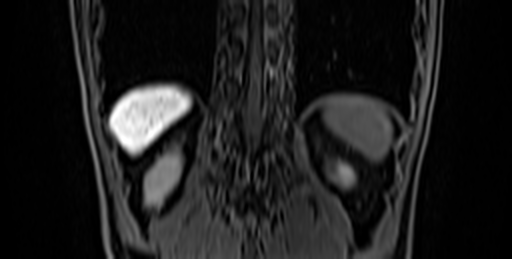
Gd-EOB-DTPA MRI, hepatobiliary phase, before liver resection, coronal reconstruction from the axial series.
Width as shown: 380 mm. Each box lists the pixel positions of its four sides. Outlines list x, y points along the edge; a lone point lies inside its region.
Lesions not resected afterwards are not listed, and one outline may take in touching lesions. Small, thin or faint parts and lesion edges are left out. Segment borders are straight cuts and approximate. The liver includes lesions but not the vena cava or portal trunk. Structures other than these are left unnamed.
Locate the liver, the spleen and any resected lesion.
The liver is seen at outline (157, 85) (172, 85) (175, 89) (180, 89) (189, 112) (185, 116) (175, 116) (165, 132) (158, 133) (155, 140) (150, 141) (148, 145) (142, 145) (140, 149) (125, 149) (120, 144) (120, 138) (114, 136) (108, 118) (118, 108) (118, 102) (124, 101) (133, 89) (154, 89). The spleen lies at outline (335, 101) (370, 101) (385, 114) (391, 130) (391, 140) (382, 157) (376, 161) (372, 157) (367, 157) (361, 149) (355, 149) (345, 137) (337, 137) (328, 128) (324, 114).
No lesion that was later resected is cut by this slice.